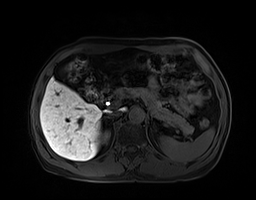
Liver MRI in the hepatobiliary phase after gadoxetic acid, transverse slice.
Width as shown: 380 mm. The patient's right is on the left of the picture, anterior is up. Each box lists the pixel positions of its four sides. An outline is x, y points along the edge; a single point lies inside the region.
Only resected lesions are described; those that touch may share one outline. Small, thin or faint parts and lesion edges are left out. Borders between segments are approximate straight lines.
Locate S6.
Outline (95, 121) (98, 121) (97, 147) (95, 154) (86, 160) (70, 159) (58, 154) (51, 147) (43, 132) (43, 131) (47, 130).
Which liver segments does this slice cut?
S5 and S6.
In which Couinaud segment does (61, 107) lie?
S5.
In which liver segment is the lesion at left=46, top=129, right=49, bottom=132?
S6, partly also S5.
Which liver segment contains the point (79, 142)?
S6.
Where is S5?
Outline (51, 78) (53, 78) (57, 83) (65, 86) (71, 91) (74, 92) (85, 103) (96, 106) (101, 112) (98, 120) (43, 130) (40, 119) (40, 110) (47, 85).